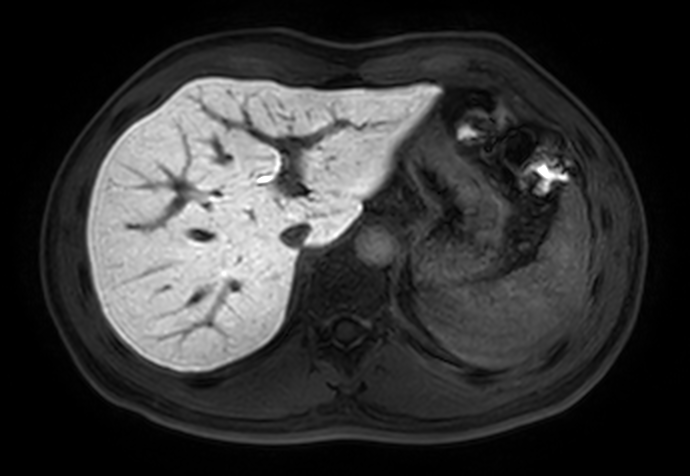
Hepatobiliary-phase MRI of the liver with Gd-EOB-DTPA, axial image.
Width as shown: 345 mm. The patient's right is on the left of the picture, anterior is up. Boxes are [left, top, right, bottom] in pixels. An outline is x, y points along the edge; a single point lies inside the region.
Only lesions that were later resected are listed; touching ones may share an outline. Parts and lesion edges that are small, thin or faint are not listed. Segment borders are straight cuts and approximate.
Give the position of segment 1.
[284, 192, 361, 245].
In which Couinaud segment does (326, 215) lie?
Segment 1.
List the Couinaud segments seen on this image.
Segments 1, 3, 4, 7 and 8.
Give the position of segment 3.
[290, 86, 437, 199].